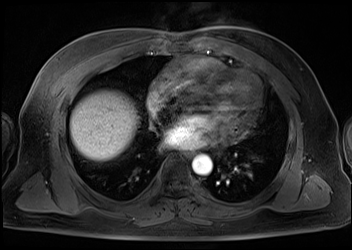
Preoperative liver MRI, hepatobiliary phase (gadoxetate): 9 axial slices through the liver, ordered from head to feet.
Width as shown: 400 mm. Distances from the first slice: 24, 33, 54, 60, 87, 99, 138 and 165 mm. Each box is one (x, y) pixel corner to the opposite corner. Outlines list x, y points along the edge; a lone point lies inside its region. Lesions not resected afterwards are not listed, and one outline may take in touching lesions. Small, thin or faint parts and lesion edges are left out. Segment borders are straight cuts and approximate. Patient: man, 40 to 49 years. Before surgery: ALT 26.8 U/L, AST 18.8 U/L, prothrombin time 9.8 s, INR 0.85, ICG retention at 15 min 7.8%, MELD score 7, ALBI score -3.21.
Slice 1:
Shows segments VII and VIII.
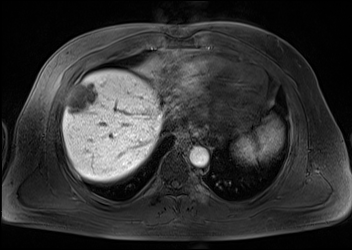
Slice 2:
Shows segments IV, VII and VIII. Liver lesion at (66, 82) to (98, 114), lying in segment VIII, measuring 44 mm on this slice, hypointense to the surrounding liver.
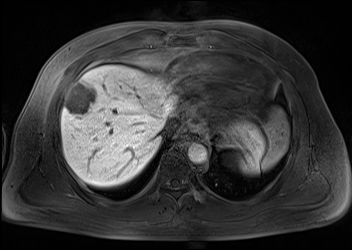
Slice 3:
Shows segments II, IV, VII and VIII. Liver lesion at (65, 82) to (96, 114), lying in segment VIII, longest diameter 42 mm here, darker than the surrounding parenchyma.
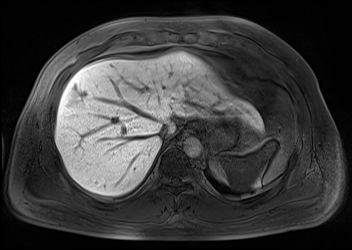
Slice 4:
Shows segments I, II, IV, VII and VIII. Liver lesion at (67, 84) to (86, 106), in segment VIII, longest diameter 27 mm here.
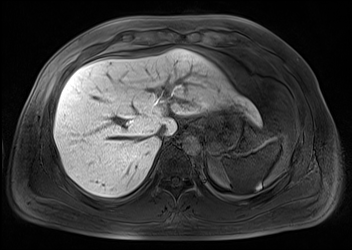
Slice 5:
Shows segments I, II, IV, VII and VIII.
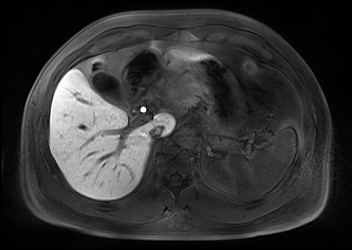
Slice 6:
Shows segments I, III, V and VI.
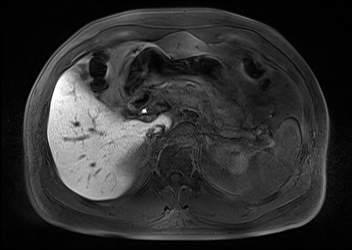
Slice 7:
Shows segments I, V and VI.
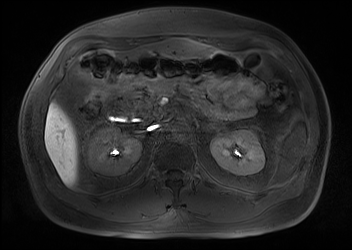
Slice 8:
Shows the liver.
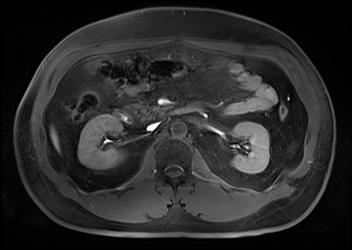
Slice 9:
Shows the liver.
Impression: liver lesion in segment VIII, up to 44 mm across; later resected. Histology of the resected specimen: hepatocellular carcinoma.
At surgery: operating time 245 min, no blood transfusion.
No post-hepatectomy liver failure of grade B or C was recorded.